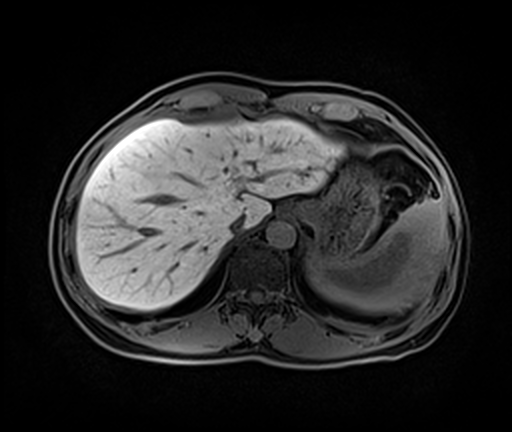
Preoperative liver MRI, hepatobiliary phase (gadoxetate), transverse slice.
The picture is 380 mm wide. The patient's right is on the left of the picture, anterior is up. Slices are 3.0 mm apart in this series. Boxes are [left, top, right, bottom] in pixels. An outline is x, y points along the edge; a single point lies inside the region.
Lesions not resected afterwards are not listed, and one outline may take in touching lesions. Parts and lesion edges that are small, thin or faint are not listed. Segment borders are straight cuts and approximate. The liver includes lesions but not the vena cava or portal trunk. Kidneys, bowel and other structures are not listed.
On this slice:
- Liver: [76, 118, 345, 309]
- Spleen: outline 400,232 407,232 413,238 413,247 403,271 381,289 371,293 358,293 324,277 332,268 349,270 363,266 364,262 379,256
This slice passes through no resected lesion.